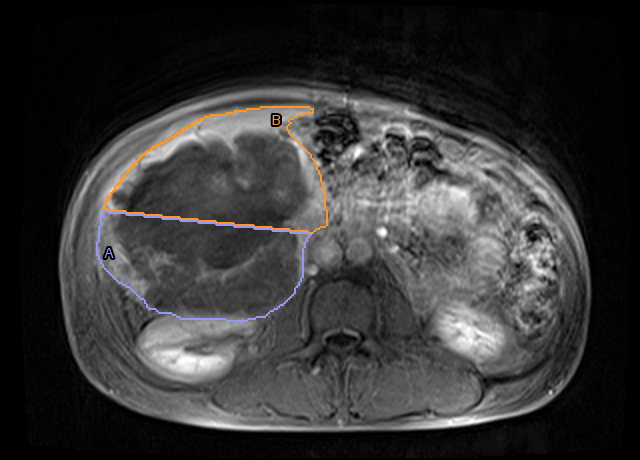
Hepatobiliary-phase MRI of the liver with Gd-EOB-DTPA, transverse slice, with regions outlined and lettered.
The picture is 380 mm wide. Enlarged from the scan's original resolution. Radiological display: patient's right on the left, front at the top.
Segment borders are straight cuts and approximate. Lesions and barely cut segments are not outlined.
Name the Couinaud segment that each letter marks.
A: segment 6
B: segment 5